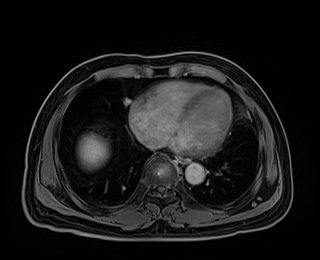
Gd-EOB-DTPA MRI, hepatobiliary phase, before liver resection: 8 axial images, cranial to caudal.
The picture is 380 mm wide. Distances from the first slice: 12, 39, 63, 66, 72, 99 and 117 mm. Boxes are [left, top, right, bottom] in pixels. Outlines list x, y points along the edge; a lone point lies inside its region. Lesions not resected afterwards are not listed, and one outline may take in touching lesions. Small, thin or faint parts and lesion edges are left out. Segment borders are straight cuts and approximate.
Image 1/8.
Seen here: segments VII and VIII.
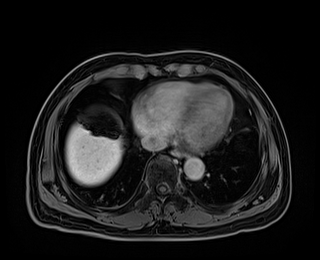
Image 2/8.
Seen here: segments VII and VIII.
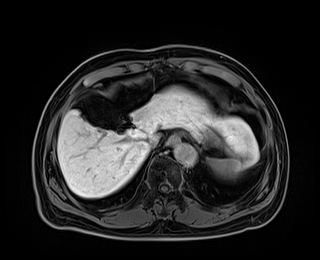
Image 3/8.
Seen here: segments II, IV, VII and VIII.
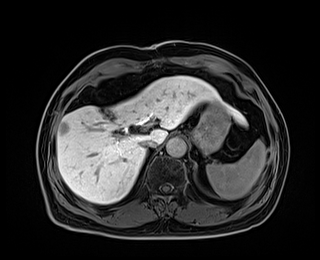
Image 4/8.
Seen here: segments I, II, IV, VII and VIII. Hepatic lesion at [58, 122, 70, 136], in segment VIII, 19 mm across on this slice, hypointense relative to the liver.
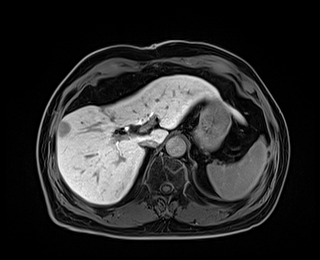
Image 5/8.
Seen here: segments I, II, IV, VII and VIII. Hepatic lesion at [58, 121, 70, 137], located in segment VIII, longest diameter 21 mm here, hypointense relative to the liver.
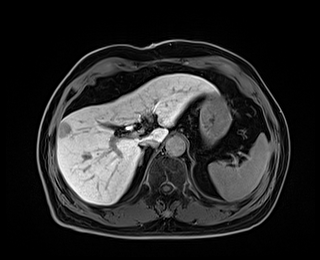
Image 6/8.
Seen here: segments I, III, IV, V and VI. Hepatic lesion at [58, 120, 74, 139], lying in segment V, measuring 26 mm on this slice, hypointense to the surrounding liver.
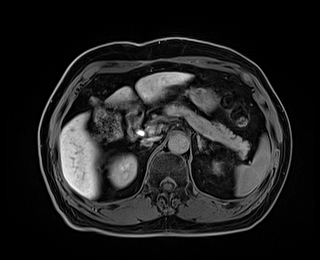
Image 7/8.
Seen here: segments III, IV, V and VI.
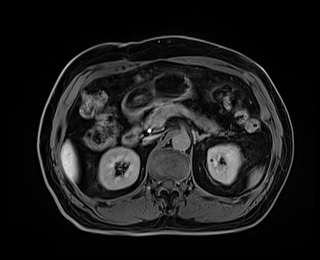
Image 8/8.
Seen here: the liver.
Overall: hepatic lesion in segment V with extension into segment VIII, up to 26 mm across; later resected. Pathology result on record: hepatocellular carcinoma. Non-tumoral liver on pathology: fibrosis or cirrhosis.